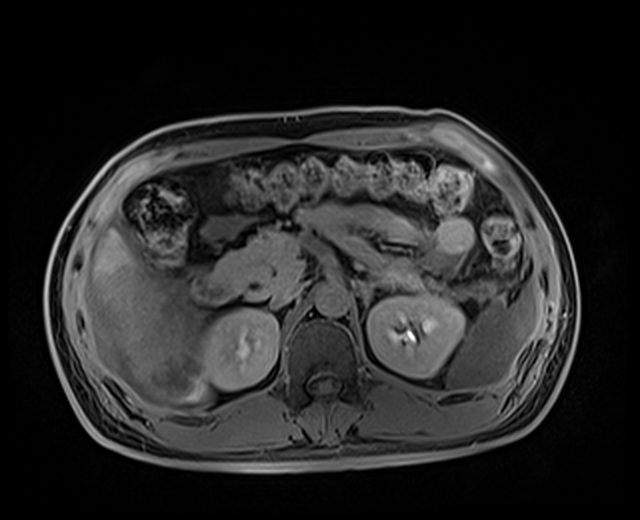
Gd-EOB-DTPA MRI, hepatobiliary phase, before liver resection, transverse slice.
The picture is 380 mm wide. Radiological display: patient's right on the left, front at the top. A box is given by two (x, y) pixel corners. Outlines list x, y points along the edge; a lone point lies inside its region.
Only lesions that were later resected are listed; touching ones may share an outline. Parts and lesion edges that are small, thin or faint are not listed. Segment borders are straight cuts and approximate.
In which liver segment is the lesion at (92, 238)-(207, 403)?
Segments V and VI.
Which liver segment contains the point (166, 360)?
Segment VI.
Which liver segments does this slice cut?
Segments V and VI.
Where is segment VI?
(110, 318)-(207, 403).
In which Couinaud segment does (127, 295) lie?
Segment V.
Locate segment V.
(92, 232)-(187, 333).